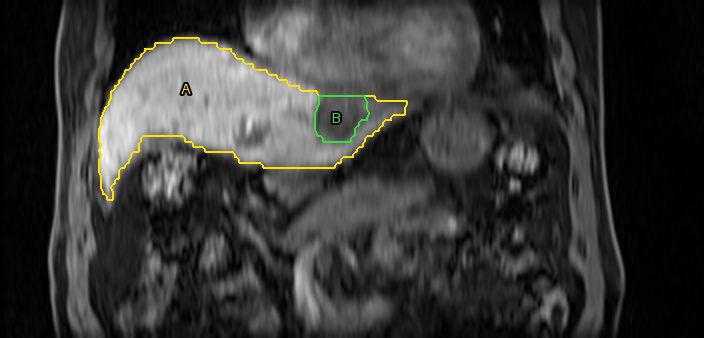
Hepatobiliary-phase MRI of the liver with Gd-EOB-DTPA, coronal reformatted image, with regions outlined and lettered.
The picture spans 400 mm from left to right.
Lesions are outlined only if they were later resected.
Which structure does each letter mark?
A: liver
B: liver lesion (later resected)